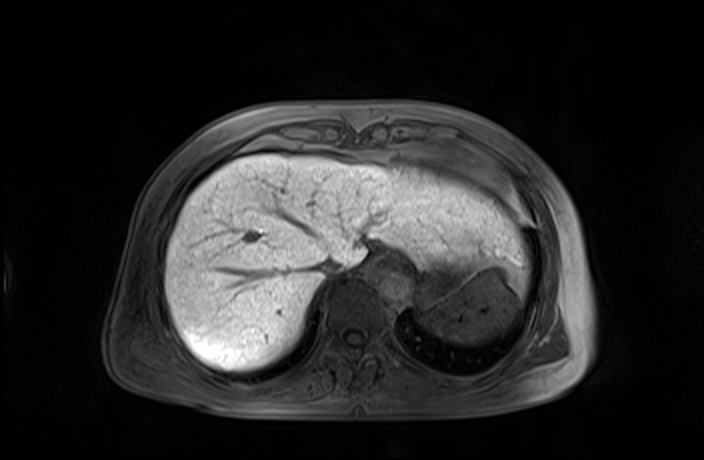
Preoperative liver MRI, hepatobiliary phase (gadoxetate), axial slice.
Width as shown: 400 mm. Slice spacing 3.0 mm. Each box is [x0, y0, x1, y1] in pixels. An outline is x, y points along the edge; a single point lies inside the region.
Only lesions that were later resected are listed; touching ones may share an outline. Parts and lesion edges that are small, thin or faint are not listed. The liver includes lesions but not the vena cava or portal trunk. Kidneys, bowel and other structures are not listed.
The liver occupies outline 254,154 313,154 459,182 517,230 525,261 514,265 485,241 461,253 414,253 362,235 367,253 357,265 331,255 315,264 325,279 285,351 255,367 208,363 176,327 166,252 194,188. The spleen is seen at outline 492,272 513,298 513,315 493,337 487,341 446,339 428,327 422,316 431,314 444,300 469,286 478,276.
This slice passes through no resected lesion.